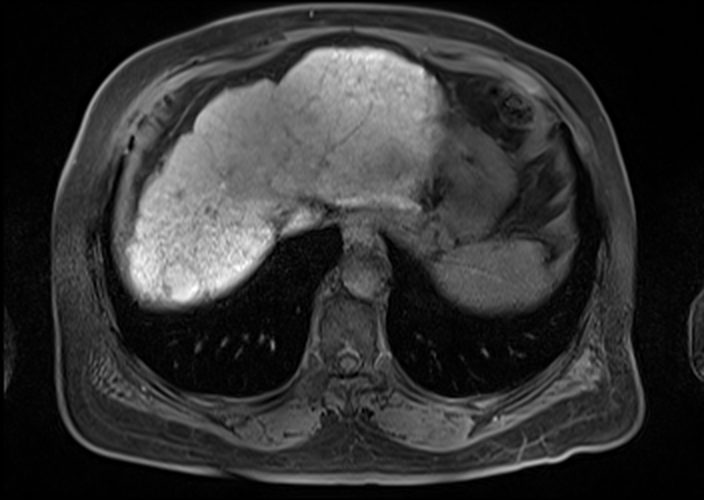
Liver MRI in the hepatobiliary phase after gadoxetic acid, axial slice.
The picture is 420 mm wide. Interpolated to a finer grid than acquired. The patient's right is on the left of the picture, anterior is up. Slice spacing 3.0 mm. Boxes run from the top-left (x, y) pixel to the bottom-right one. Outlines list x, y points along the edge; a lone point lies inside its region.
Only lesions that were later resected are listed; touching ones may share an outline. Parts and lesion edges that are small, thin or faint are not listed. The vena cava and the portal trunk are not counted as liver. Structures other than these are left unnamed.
The liver is seen at (128, 46) to (441, 303). The spleen lies at (442, 242) to (549, 309). The focal liver lesion occupies (160, 262) to (199, 303), measuring 25 mm on this slice.